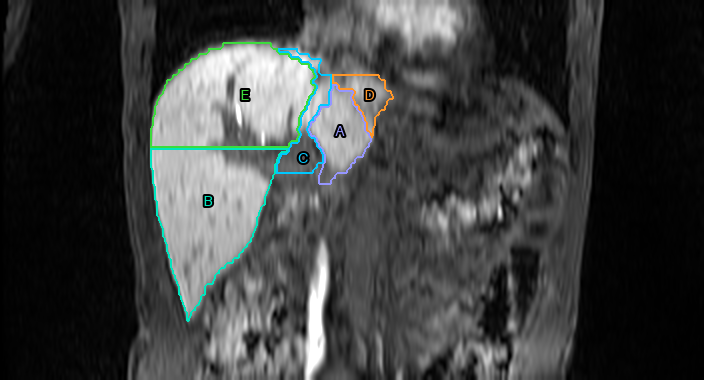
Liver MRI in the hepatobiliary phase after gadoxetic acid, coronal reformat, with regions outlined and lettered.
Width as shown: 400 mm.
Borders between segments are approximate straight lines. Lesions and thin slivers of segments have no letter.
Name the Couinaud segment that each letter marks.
A: S1
B: S5
C: S4
D: S2
E: S8